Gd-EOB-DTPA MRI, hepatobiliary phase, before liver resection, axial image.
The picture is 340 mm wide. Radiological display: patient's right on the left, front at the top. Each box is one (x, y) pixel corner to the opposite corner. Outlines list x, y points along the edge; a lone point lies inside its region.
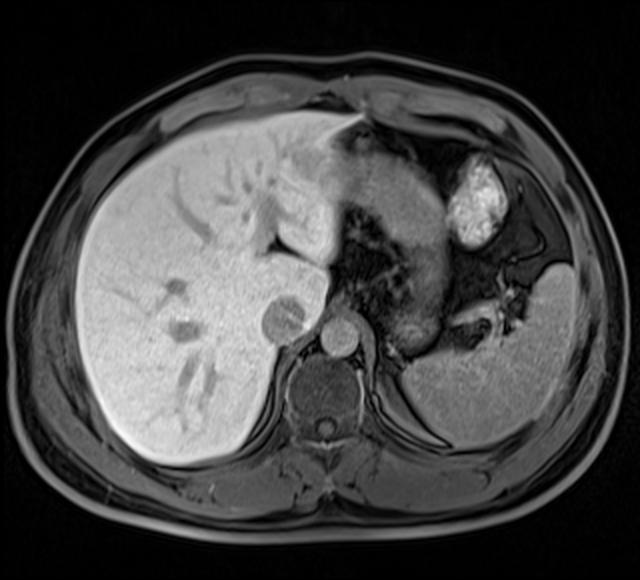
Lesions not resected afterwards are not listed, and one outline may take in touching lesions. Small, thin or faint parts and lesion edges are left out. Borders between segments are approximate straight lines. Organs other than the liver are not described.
{"Couinaud segment I": "outline 278,252 315,262 323,266 329,276 323,309 307,331 302,331 304,310 293,299 272,299 268,293 264,266 266,260", "Couinaud segment II": "outline 288,112 329,112 353,118 333,136 339,195 333,216 333,247 323,265 300,257 278,233 280,210 264,120", "Couinaud segment IV": "outline 254,120 263,120 277,198 277,205 263,216 269,232 265,244 269,257 263,266 263,277 134,171 182,136", "Couinaud segment VII": "outline 92,324 261,324 275,357 261,405 241,443 225,453 179,463 152,459 132,447 110,423 84,365 78,326", "Couinaud segment VIII": "outline 132,170 263,278 273,301 267,306 261,323 78,325 76,280 84,238 102,202", "focal liver lesion": "outline 294,146 307,146 327,152 327,169 319,181 304,181 303,179 290,181 288,179 290,152; lying in Couinaud segment II; longest diameter 25 mm here"}